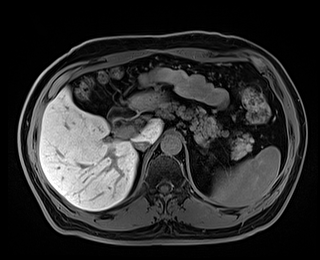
Gadoxetic acid (Gd-EOB-DTPA) enhanced liver MRI, hepatobiliary phase, transverse slice.
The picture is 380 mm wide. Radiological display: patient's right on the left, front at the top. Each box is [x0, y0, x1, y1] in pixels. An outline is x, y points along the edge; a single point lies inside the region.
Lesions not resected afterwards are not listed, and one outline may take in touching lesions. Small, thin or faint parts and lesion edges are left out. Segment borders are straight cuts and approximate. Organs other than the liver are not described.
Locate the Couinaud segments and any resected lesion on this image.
Segment 1: (151, 133). Segment 5 lies at (70, 137). Segment 6 lies at (97, 186).
No resected lesion lies on this slice.